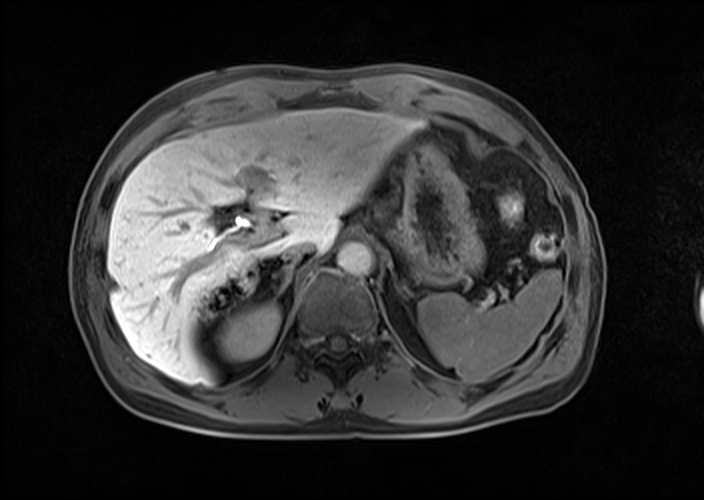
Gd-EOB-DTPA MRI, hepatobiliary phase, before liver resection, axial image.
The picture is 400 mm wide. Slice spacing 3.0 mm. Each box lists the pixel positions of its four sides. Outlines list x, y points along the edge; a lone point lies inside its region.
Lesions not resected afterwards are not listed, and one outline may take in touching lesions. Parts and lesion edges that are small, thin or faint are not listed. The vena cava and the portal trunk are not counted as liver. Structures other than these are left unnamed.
The liver lies at outline (316, 108) (425, 118) (425, 125) (387, 156) (367, 191) (339, 218) (341, 227) (325, 253) (316, 255) (313, 243) (296, 243) (281, 255) (246, 265) (241, 275) (212, 285) (197, 300) (195, 337) (217, 380) (213, 387) (184, 385) (144, 363) (122, 335) (108, 291) (108, 236) (130, 172) (162, 144) (206, 128). The spleen lies at outline (542, 270) (559, 272) (559, 295) (543, 327) (519, 355) (479, 379) (468, 379) (455, 365) (440, 361) (418, 323) (420, 300) (451, 294) (463, 300) (465, 309) (479, 320) (511, 306).